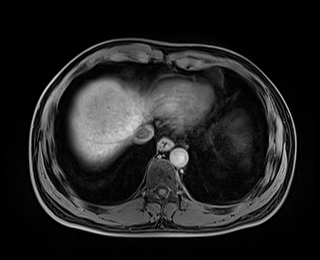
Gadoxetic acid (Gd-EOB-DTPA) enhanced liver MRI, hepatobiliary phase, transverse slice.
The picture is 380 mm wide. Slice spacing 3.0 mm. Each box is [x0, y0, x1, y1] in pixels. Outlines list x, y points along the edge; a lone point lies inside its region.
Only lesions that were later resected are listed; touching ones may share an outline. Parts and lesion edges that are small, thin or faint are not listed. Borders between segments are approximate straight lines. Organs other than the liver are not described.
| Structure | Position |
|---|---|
| segment IV (left medial section) | outline 101,79 113,80 122,87 133,90 139,96 144,110 143,117 135,128 82,91 90,83 |
| segment VII (right posterior section, superior) | outline 123,142 123,144 110,157 98,164 93,164 92,163 87,162 79,154 84,152 91,151 95,149 98,149 99,148 102,148 106,146 109,146 114,144 117,144 118,143 122,143 |
| segment VIII (right anterior section, superior) | outline 81,91 131,126 134,129 132,133 122,142 78,153 71,134 70,116 76,97 |
No resected lesion lies on this slice.